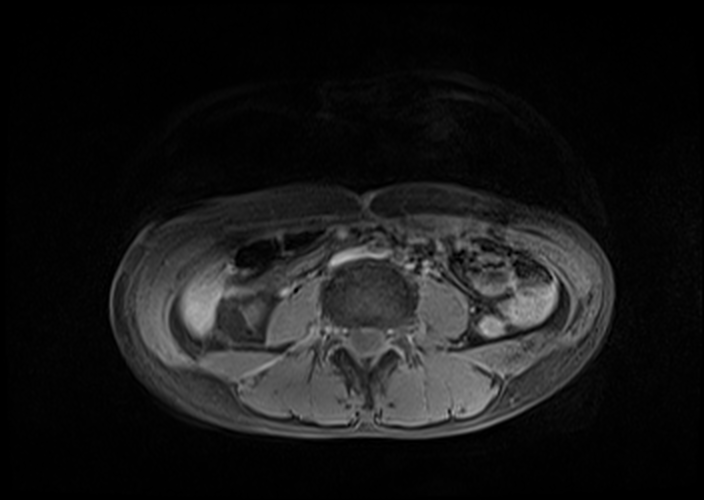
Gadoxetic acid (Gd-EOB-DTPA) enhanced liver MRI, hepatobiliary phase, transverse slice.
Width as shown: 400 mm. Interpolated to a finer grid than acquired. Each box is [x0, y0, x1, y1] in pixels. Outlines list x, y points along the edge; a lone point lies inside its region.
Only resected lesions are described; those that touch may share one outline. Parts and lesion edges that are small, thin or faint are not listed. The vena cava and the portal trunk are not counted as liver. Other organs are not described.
{"liver": "[182, 278, 221, 337]"}